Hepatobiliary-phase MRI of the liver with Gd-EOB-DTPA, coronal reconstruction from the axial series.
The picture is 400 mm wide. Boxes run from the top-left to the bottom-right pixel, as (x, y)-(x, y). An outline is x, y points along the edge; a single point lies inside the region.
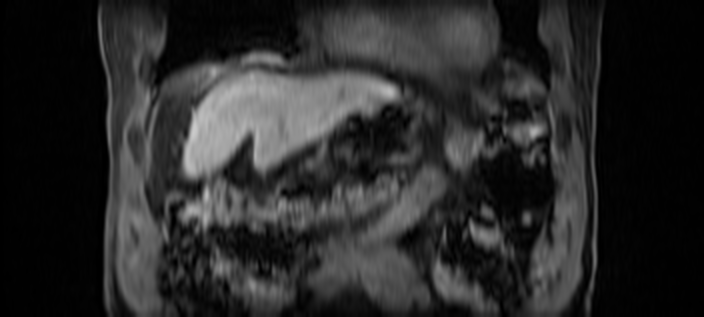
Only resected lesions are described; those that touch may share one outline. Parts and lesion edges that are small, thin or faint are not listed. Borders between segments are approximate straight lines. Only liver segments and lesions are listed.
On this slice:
- Segment II (left lateral section, superior): outline (326, 74) (374, 74) (377, 79) (384, 79) (387, 85) (393, 85) (395, 93) (391, 99) (377, 99) (374, 105) (365, 105) (362, 110) (296, 110) (305, 100) (311, 100) (313, 95) (326, 88)
- Segment III (left lateral section, inferior): outline (289, 111) (349, 111) (349, 114) (336, 121) (330, 131) (315, 136) (312, 142) (305, 142) (302, 147) (295, 147) (268, 168) (257, 168) (254, 132) (262, 132) (270, 122) (276, 122) (279, 116) (286, 116)
- Segment IV (left medial section): outline (237, 74) (284, 74) (287, 79) (325, 74) (325, 88) (270, 121) (262, 131) (243, 136) (220, 173) (185, 173) (184, 149) (194, 112) (214, 85) (222, 85)
This slice passes through no resected lesion.